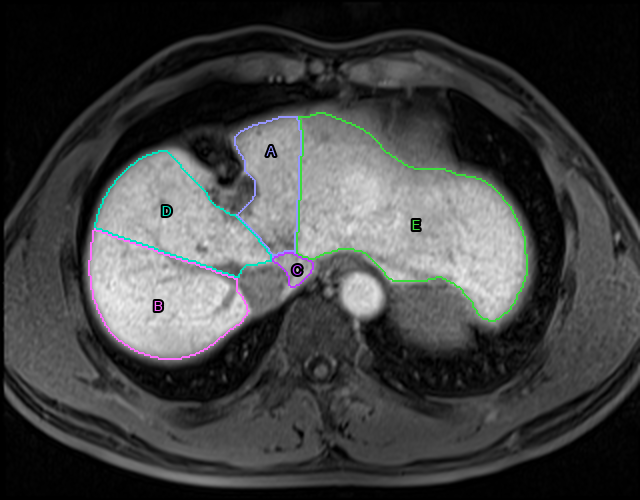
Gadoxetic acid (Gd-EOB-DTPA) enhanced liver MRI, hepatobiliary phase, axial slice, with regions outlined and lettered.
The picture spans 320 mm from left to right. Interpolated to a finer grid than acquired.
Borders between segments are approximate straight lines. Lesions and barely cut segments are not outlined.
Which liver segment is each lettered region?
A: Couinaud segment IV
B: Couinaud segment VII
C: Couinaud segment I
D: Couinaud segment VIII
E: Couinaud segment II